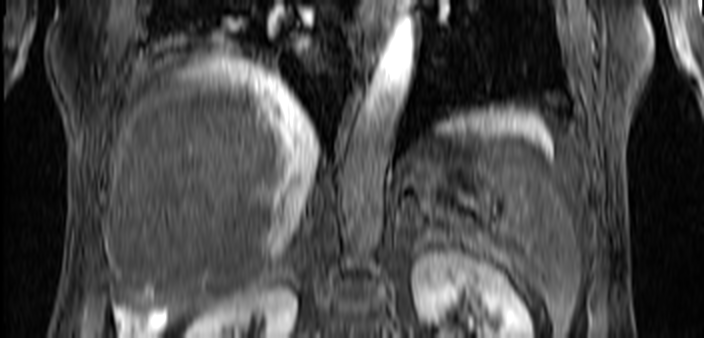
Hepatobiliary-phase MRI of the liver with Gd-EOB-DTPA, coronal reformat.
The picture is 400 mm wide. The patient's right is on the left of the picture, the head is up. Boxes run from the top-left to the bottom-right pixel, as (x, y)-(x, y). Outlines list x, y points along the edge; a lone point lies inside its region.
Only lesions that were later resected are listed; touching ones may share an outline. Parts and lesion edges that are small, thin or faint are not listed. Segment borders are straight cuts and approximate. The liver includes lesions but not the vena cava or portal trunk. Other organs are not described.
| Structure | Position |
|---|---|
| liver | outline (181, 53) (240, 53) (262, 63) (307, 117) (317, 157) (293, 241) (270, 274) (227, 289) (222, 300) (195, 300) (186, 311) (170, 311) (157, 337) (118, 337) (104, 233) (110, 215) (106, 202) (116, 188) (124, 146) (120, 112) (154, 90) (157, 79) (184, 69) (190, 59) and outline (479, 106) (524, 106) (527, 111) (536, 111) (539, 120) (549, 128) (555, 154) (553, 162) (540, 151) (537, 142) (521, 142) (518, 136) (440, 135) (437, 121) (451, 121) (453, 116) (464, 116) |
| spleen | outline (497, 137) (504, 137) (507, 143) (527, 143) (573, 223) (577, 283) (565, 337) (554, 337) (554, 318) (546, 310) (542, 291) (530, 278) (530, 260) (510, 202) (492, 194) (478, 178) (480, 143) (494, 143) |
| focal liver lesion | outline (190, 85) (250, 90) (265, 117) (279, 165) (265, 180) (277, 196) (269, 257) (239, 289) (211, 289) (188, 305) (173, 305) (157, 337) (118, 337) (108, 223) (120, 154) (137, 116) (168, 100) (169, 90); in segment V with extension into segment VIII; measuring 159 mm on this slice; hypointense relative to the liver |